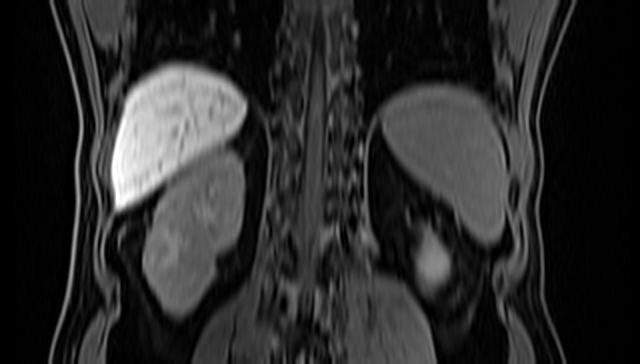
Preoperative liver MRI, hepatobiliary phase (gadoxetate), coronal reconstruction from the axial series.
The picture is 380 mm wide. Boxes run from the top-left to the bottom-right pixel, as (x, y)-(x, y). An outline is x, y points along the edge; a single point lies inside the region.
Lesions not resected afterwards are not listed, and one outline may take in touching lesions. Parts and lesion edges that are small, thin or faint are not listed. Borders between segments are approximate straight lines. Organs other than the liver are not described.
Segment VI: outline (120, 126) (240, 126) (241, 130) (237, 130) (222, 146) (208, 146) (206, 151) (199, 151) (184, 166) (179, 166) (153, 186) (150, 196) (143, 196) (126, 211) (113, 211) (112, 153). Segment VII: outline (171, 66) (192, 66) (195, 71) (210, 71) (213, 76) (222, 76) (227, 86) (234, 86) (241, 92) (245, 102) (243, 125) (120, 125) (122, 107) (140, 82) (146, 81) (153, 71) (168, 71).
This slice passes through no resected lesion.